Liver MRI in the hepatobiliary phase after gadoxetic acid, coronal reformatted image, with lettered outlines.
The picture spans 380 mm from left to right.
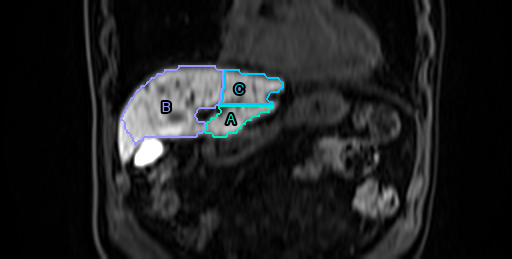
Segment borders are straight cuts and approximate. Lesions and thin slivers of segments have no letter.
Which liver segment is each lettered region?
A: segment III (left lateral section, inferior)
B: segment IV (left medial section)
C: segment II (left lateral section, superior)